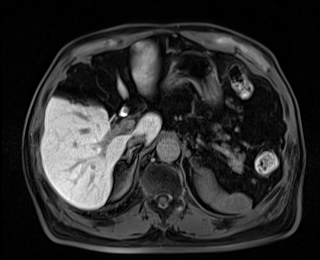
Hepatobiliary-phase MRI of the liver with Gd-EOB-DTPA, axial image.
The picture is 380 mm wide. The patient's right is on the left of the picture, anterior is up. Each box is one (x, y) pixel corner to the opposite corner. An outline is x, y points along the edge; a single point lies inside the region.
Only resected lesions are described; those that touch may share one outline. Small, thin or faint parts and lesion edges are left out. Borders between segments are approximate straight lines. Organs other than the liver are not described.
Segment 1 is seen at outline 150,112 159,116 161,119 161,126 153,140 146,145 145,143 147,139 144,135 133,134 132,132 136,128 139,120 145,114. Segment 3 is seen at outline 145,39 151,40 159,52 159,74 156,81 155,91 149,95 144,95 140,92 131,74 132,48 136,43. Segment 4 lies at outline 53,97 61,97 69,101 77,103 80,105 85,105 86,104 100,105 106,113 106,116 108,119 109,126 103,124 96,120 94,120 76,111 74,111 56,102 50,100 and outline 118,73 120,74 121,82 128,92 128,96 126,98 123,98 121,96 120,92 117,87 117,82 118,81 118,80 117,79 117,74. Segment 5 occupies outline 49,101 105,125 118,133 125,135 128,134 128,140 122,153 45,168 41,158 41,138 45,130 46,109. Segment 6 occupies outline 118,154 122,154 116,162 113,172 111,174 112,189 105,202 95,209 80,207 64,198 52,185 46,175 46,168.